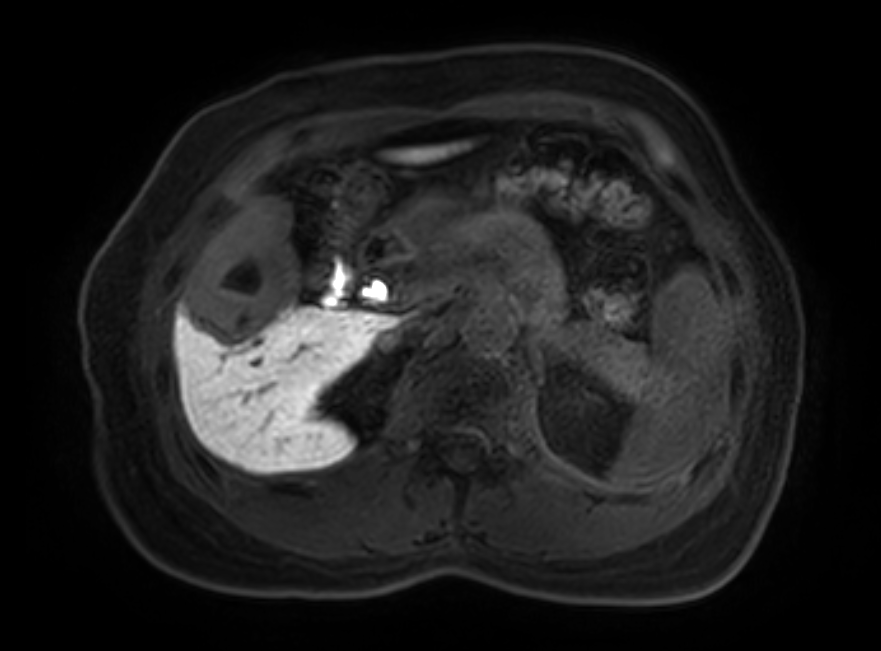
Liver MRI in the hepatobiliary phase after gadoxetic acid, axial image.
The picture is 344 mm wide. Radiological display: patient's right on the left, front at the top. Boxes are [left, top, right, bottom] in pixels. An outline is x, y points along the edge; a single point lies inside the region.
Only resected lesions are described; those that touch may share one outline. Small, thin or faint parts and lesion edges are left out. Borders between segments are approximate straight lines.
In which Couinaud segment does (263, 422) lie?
Segment VI (right posterior section, inferior).
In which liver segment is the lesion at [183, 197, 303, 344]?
Segment V.
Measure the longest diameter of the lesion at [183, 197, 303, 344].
About 63 mm.
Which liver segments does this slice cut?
Segments V and VI.
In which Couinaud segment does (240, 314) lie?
Segment V (right anterior section, inferior).